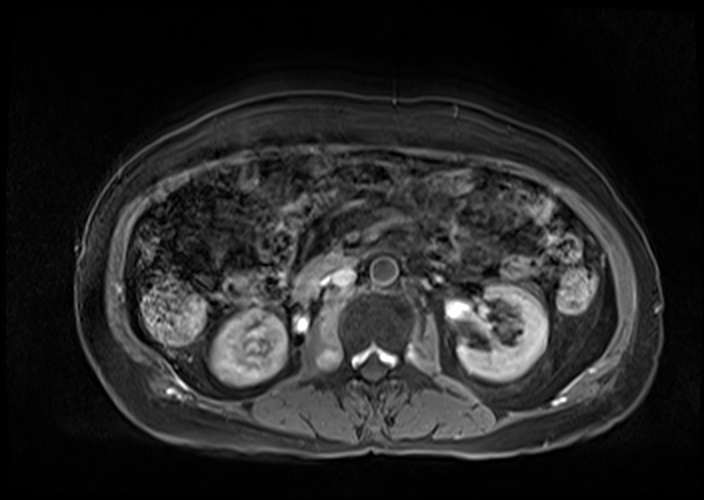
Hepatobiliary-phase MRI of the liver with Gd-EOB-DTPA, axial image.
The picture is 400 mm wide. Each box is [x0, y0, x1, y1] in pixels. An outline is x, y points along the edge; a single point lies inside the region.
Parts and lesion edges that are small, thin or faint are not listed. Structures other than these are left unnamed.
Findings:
- Right paraspinal musculature: outline 302,388 333,392 340,404 350,392 365,396 367,411 363,421 355,426 355,437 342,439 326,437 317,431 304,433 284,429 270,425 256,415 254,406 260,396
- Left paraspinal musculature: outline 422,390 459,396 485,406 493,414 493,423 473,435 434,437 430,431 417,437 396,437 392,433 394,416 386,409 388,396 392,392 405,392 411,396